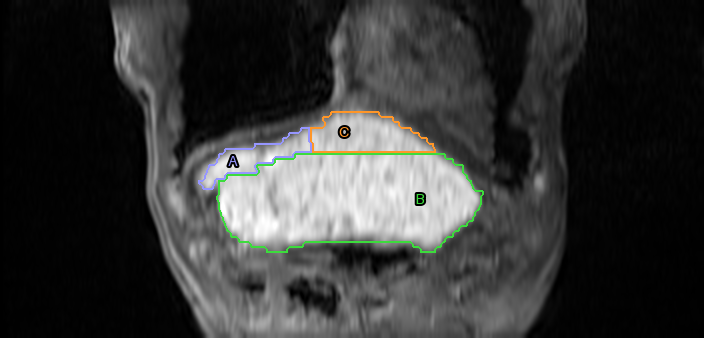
Preoperative liver MRI, hepatobiliary phase (gadoxetate), coronal reformat, with regions outlined and lettered.
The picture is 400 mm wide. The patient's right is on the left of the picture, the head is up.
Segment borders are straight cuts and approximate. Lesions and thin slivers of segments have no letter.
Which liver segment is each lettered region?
A: S4
B: S3
C: S2